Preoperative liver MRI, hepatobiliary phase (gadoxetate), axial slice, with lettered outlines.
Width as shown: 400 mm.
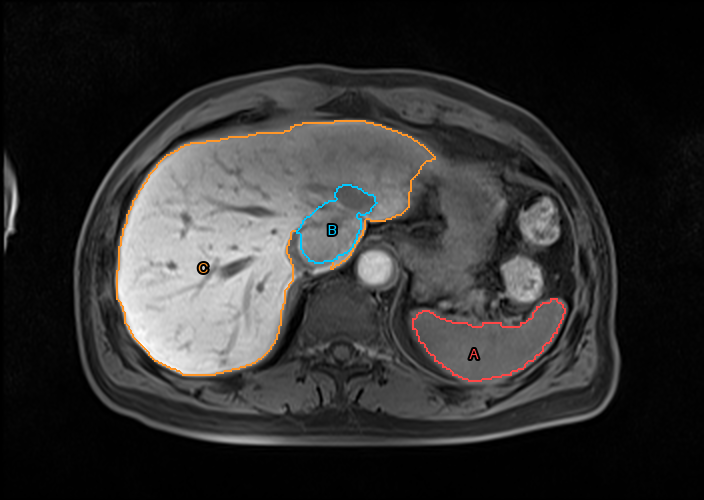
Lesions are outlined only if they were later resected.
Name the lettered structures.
A: spleen
B: lesion (later resected)
C: liver